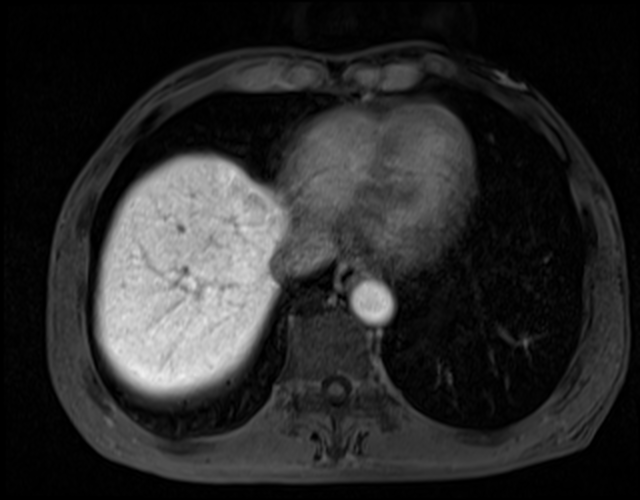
Preoperative liver MRI, hepatobiliary phase (gadoxetate), transverse slice.
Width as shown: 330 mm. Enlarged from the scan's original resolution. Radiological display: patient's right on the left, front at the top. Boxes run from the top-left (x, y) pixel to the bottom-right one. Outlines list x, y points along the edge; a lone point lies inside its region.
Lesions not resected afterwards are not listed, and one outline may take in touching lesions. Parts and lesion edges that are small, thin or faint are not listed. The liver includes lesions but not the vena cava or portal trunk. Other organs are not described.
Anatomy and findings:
- Liver: outline 180,152 223,156 269,186 287,206 289,231 267,268 269,279 279,286 277,299 245,363 215,389 195,395 160,395 132,387 110,365 96,329 96,278 100,273 104,236 120,200 136,180
This slice passes through no resected lesion.